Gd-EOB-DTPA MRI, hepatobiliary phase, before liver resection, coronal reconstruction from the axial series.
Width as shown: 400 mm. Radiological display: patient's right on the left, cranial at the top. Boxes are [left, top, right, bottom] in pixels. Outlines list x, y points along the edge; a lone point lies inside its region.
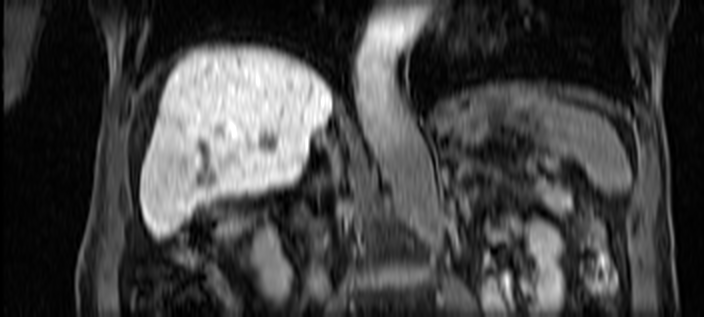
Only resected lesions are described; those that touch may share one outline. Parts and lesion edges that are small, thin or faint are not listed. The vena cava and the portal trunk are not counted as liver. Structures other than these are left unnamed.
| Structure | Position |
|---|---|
| liver | [140, 42, 331, 237] |
| spleen | outline 501,90 532,95 534,100 556,100 559,106 588,111 607,122 627,170 623,188 606,194 593,184 580,159 552,141 540,115 519,110 516,105 493,105 492,96 |
This slice passes through no resected lesion.